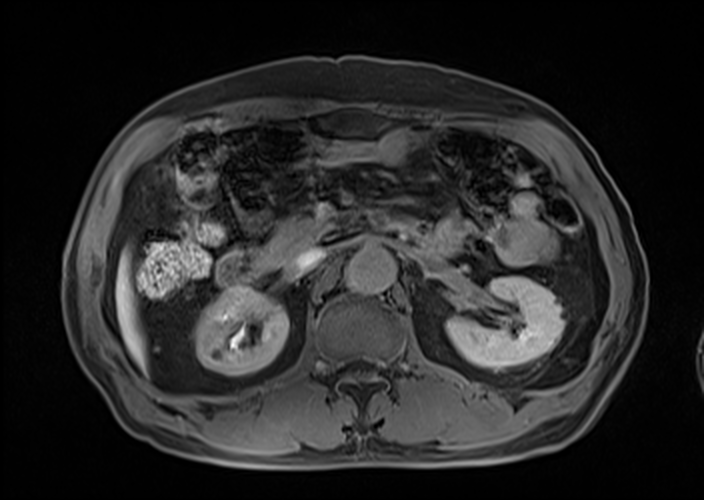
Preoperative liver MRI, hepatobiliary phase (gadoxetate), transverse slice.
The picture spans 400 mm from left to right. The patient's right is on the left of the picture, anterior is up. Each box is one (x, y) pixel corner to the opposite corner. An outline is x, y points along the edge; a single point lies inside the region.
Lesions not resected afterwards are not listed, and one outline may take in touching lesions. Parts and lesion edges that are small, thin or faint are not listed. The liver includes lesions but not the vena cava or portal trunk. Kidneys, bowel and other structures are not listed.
The liver is seen at outline 122,264 135,329 143,344 143,363 140,363 130,351 124,339 120,318 118,317 116,288 118,287 118,276. The right back muscle group (paraspinal) is seen at (206, 386) to (357, 453). The left back muscle group (paraspinal) is seen at (368, 384) to (517, 449).
This slice passes through no resected lesion.